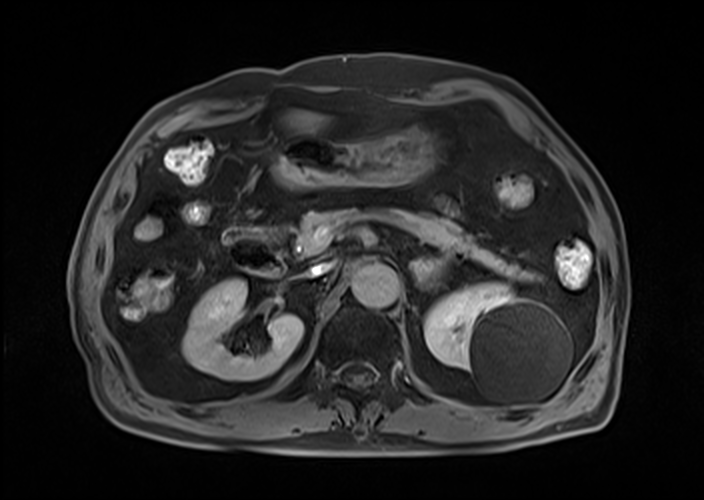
Gd-EOB-DTPA MRI, hepatobiliary phase, before liver resection, axial slice.
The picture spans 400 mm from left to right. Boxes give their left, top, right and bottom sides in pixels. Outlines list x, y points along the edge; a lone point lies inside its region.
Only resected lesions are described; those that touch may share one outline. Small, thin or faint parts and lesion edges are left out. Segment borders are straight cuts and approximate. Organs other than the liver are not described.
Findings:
- Segment 3: (294, 117)
This slice passes through no resected lesion.